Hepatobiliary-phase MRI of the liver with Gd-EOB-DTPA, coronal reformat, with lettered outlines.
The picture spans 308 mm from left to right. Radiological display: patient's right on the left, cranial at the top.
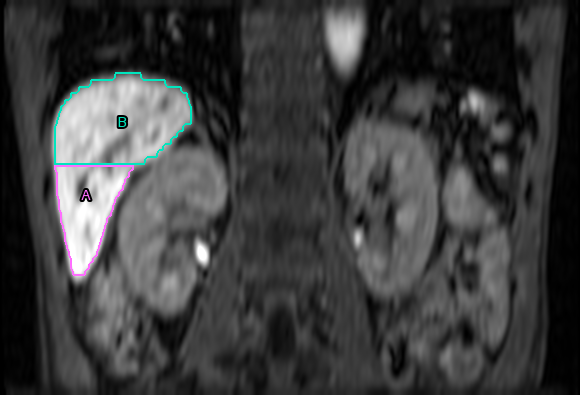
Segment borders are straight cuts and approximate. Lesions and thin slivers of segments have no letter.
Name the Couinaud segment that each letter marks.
A: S6
B: S7